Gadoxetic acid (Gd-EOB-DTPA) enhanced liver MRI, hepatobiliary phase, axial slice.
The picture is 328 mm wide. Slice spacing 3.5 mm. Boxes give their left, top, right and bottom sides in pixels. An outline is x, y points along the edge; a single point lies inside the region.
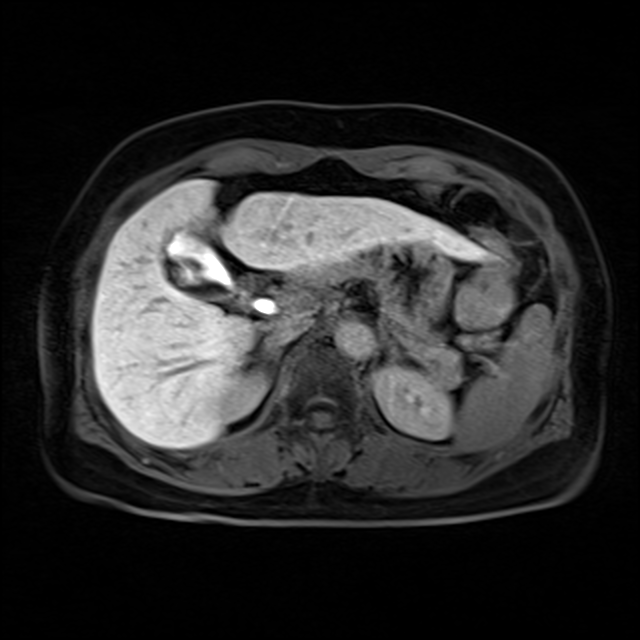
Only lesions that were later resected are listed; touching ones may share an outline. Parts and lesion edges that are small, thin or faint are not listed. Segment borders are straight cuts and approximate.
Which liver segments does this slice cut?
Segments III, IV, V and VI.
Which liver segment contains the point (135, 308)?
Segment V.